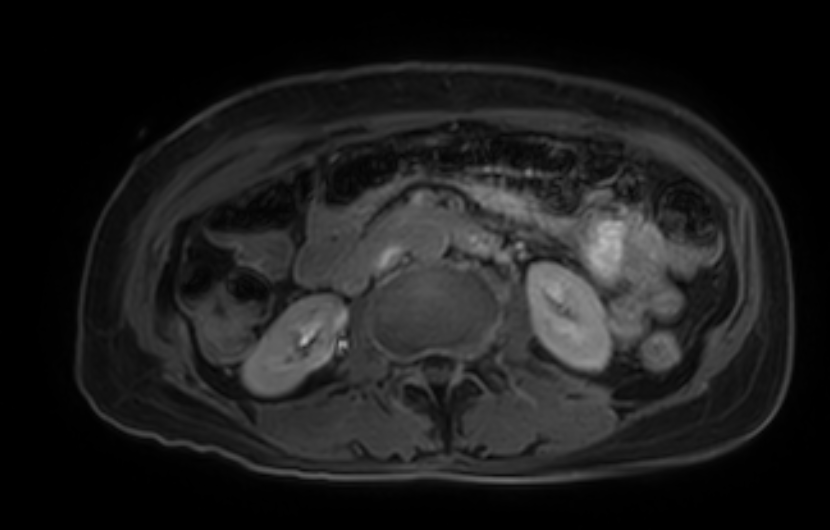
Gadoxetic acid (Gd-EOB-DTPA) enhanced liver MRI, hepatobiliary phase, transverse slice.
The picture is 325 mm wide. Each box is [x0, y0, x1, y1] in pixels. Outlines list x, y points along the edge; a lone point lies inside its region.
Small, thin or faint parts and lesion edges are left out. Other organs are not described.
The right paraspinal musculature occupies outline 335,402 377,405 385,412 392,405 421,418 426,423 423,450 415,444 415,453 404,458 396,453 377,457 353,439 345,445 351,457 323,458 279,449 259,431 256,410 319,409. Left paraspinal musculature: outline 517,391 598,405 612,413 614,425 601,440 552,454 535,452 548,442 545,437 533,439 512,456 480,456 486,451 483,444 470,450 461,416 467,406 482,397 511,398.